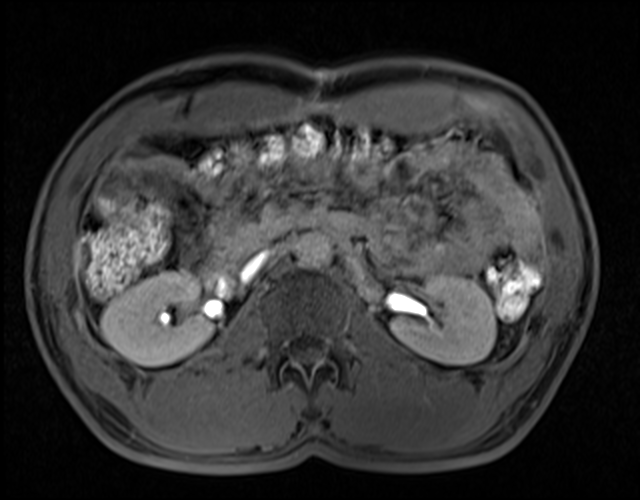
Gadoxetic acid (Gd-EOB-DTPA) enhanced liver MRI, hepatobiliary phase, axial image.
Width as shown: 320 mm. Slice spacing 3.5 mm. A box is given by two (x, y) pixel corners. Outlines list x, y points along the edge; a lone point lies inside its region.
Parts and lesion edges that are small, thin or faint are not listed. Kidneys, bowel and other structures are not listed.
Anatomy and findings:
- Right back muscle group (paraspinal): (140, 372)-(301, 451)
- Left back muscle group (paraspinal): (322, 362)-(485, 445)